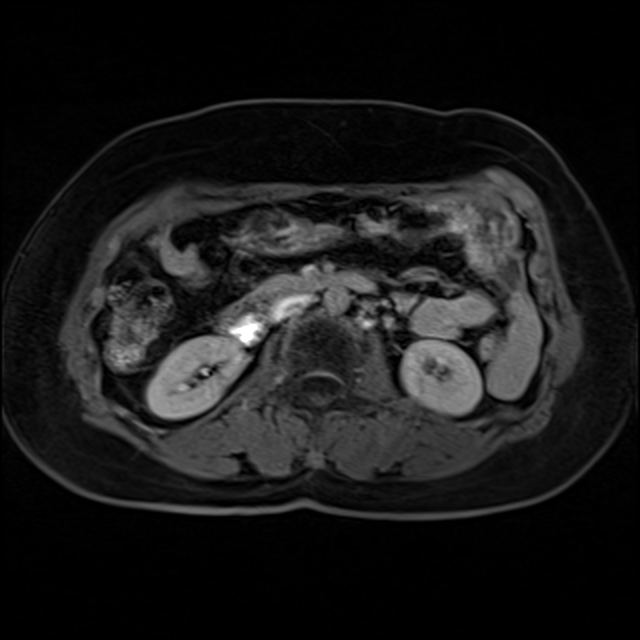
Liver MRI in the hepatobiliary phase after gadoxetic acid, axial slice.
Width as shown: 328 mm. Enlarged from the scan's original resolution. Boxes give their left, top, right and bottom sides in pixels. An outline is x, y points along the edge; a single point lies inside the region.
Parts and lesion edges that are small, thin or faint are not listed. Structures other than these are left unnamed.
The right paraspinal muscle group (erector spinae) is seen at outline (260, 408) (283, 412) (303, 428) (303, 445) (293, 454) (291, 469) (281, 475) (262, 473) (247, 453) (239, 451) (229, 454) (241, 466) (239, 473) (202, 473) (174, 461) (158, 447) (158, 438) (166, 432). The left paraspinal muscle group (erector spinae) lies at outline (380, 416) (416, 424) (459, 426) (462, 432) (477, 432) (477, 445) (465, 463) (445, 471) (404, 475) (400, 466) (392, 463) (387, 469) (372, 471) (365, 479) (348, 477) (318, 447) (316, 438) (324, 418).